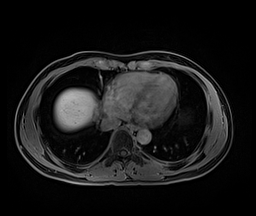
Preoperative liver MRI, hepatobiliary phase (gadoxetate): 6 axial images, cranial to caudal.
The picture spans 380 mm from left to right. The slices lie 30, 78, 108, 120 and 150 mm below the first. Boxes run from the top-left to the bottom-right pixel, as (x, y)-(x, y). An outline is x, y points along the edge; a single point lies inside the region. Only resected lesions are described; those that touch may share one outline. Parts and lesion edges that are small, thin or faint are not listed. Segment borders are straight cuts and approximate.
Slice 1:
Seen here: Couinaud segments IV, VII and VIII.
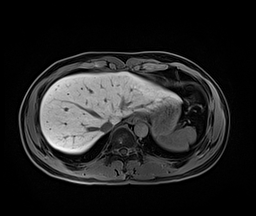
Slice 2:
Seen here: Couinaud segments I, II, IV, VII and VIII.
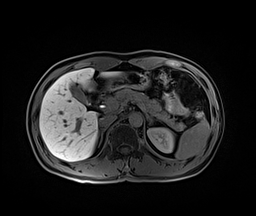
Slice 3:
Seen here: Couinaud segments III, IV, V and VI.
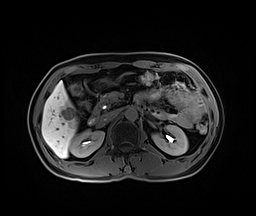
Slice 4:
Seen here: Couinaud segments V and VI. Liver lesion at (61, 107)-(74, 119), lying in Couinaud segment V, 21 mm across on this slice, hypointense relative to the liver.
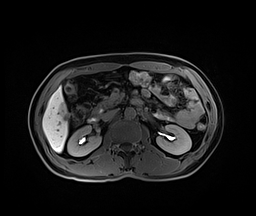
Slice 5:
Seen here: Couinaud segments V and VI. Liver lesion at (64, 113)-(69, 120), in Couinaud segment V, measuring 12 mm on this slice, hypointense relative to the liver.
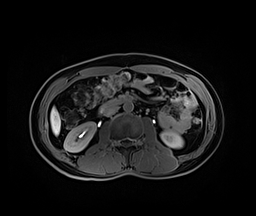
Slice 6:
Seen here: the liver.
Overall: liver lesion in Couinaud segment V, up to 21 mm across; later resected. Histology of the resected specimen: intrahepatic cholangiocarcinoma.